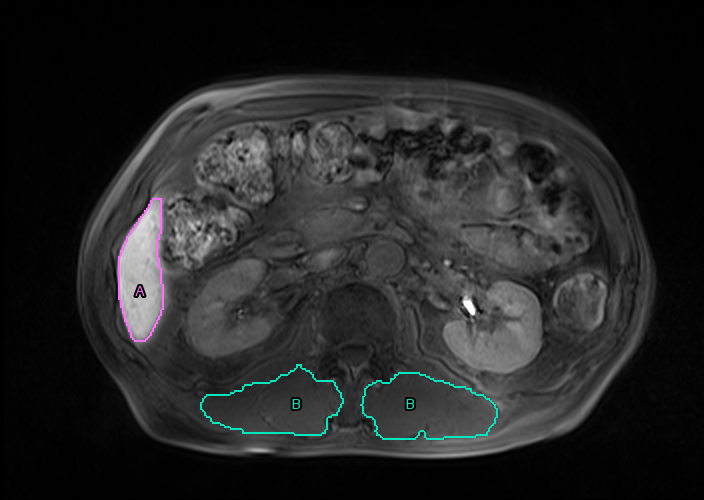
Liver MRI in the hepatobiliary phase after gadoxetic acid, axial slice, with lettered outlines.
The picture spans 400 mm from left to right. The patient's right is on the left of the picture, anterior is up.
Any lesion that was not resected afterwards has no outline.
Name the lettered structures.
A: liver
B: back muscle group (paraspinal)